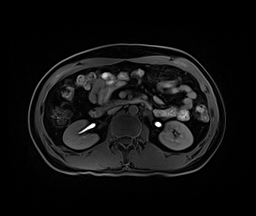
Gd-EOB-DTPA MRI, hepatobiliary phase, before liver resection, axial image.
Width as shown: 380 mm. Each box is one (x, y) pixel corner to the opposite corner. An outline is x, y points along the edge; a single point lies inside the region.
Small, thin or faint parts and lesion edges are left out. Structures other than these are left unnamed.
{"right paraspinal muscle group": "outline 105,143 108,143 108,147 110,149 112,146 115,146 117,149 121,151 122,162 120,167 77,166 72,164 67,159 67,157 70,156 86,156 91,151", "left paraspinal muscle group": "outline 145,147 152,147 162,153 163,155 185,156 185,160 182,164 174,167 136,167 129,158 128,152 132,150 140,150"}